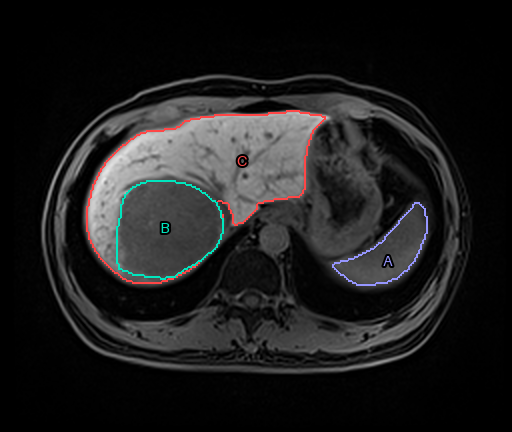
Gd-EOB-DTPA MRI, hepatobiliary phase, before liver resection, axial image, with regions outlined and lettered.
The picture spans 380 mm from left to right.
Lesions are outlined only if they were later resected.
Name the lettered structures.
A: spleen
B: hepatic lesion (later resected)
C: liver